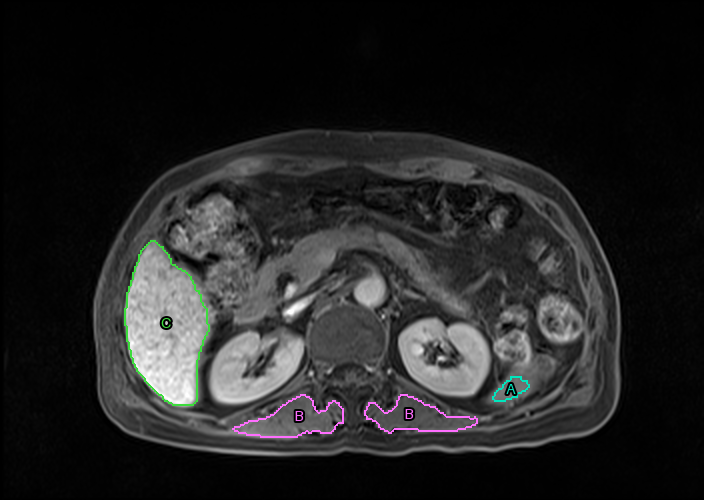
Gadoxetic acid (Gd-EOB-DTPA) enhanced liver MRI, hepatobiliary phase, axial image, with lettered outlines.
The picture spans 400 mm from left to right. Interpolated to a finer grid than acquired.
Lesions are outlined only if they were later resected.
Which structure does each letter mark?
A: spleen
B: paraspinal muscle group (erector spinae)
C: liver